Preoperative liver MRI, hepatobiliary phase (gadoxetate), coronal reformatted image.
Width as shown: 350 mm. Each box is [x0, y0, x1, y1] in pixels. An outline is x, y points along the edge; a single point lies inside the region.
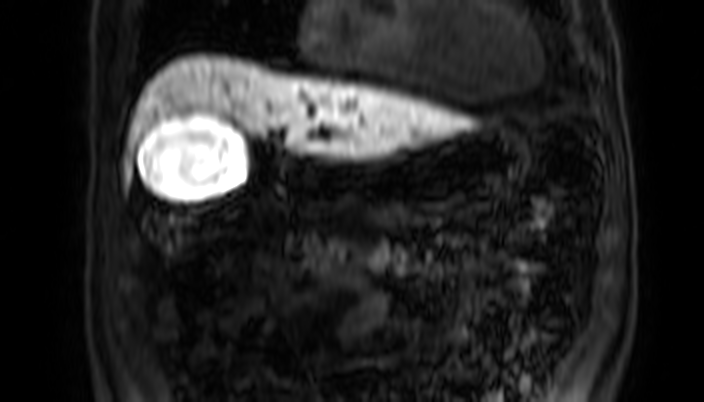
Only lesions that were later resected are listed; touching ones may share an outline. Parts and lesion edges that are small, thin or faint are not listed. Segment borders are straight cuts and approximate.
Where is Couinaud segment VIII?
Outline 165,68 169,68 171,95 175,107 166,108 164,112 156,112 146,124 140,124 139,127 147,129 146,132 135,132 134,121 138,105 148,85.
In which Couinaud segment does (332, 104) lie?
Couinaud segment II.
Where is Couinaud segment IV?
Outline 187,56 226,56 228,60 256,64 278,76 308,76 315,81 311,103 298,124 292,128 272,128 270,132 249,132 231,116 219,116 217,112 177,108 170,65.
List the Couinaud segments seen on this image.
Couinaud segments II, III, IV and VIII.